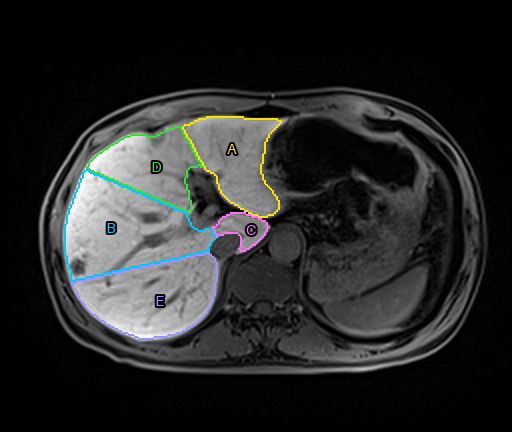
Liver MRI in the hepatobiliary phase after gadoxetic acid, transverse slice, with regions outlined and lettered.
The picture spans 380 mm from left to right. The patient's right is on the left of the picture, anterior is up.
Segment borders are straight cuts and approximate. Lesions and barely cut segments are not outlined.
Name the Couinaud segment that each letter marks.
A: segment III (left lateral section, inferior)
B: segment VIII (right anterior section, superior)
C: segment I (caudate lobe)
D: segment IV (left medial section)
E: segment VII (right posterior section, superior)